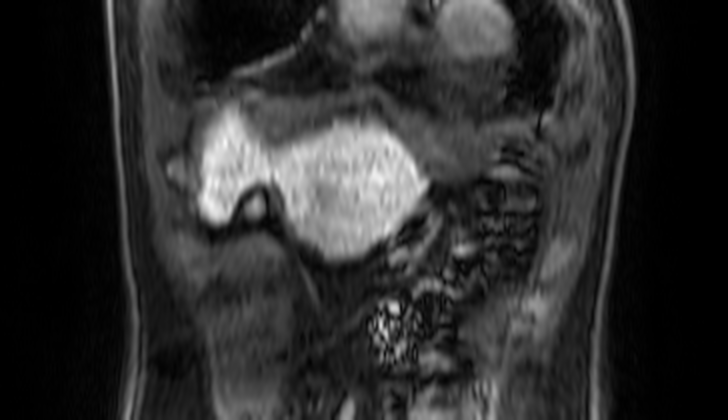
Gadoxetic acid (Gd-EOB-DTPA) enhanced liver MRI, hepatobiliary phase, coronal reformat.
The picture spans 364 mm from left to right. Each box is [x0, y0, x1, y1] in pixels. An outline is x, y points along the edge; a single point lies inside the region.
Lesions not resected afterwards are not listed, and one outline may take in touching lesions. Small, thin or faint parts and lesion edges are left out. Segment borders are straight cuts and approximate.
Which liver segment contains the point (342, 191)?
S3.
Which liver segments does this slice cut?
S3 and S4.